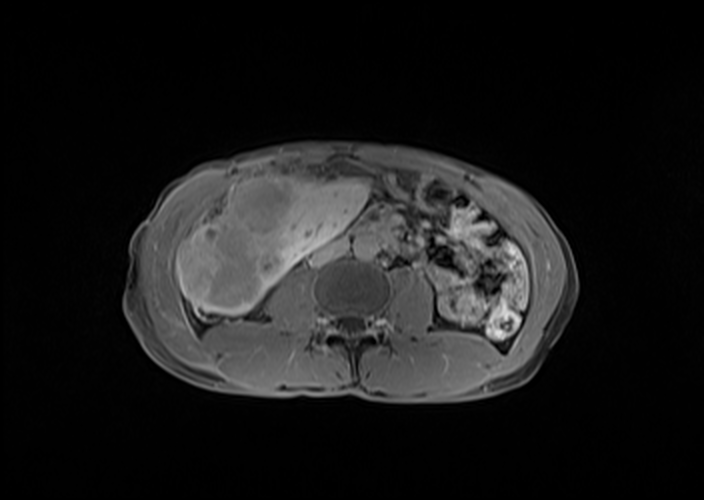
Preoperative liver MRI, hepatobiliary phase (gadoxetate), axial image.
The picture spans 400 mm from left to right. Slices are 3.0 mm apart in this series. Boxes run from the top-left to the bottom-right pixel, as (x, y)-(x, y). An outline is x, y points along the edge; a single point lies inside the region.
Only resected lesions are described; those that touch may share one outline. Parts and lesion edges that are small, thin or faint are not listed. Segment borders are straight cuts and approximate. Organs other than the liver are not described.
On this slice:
- Segment 4: outline (280, 178) (299, 184) (300, 188) (309, 188) (314, 184) (335, 184) (340, 180) (365, 180) (367, 197) (353, 221) (340, 229) (335, 237) (322, 243) (280, 185)
- Segment 5: outline (254, 172) (271, 172) (279, 176) (279, 185) (323, 244) (293, 267) (288, 267) (214, 217) (228, 205) (238, 184)
- Segment 6: outline (210, 218) (217, 218) (291, 268) (245, 313) (228, 315) (204, 309) (188, 301) (180, 289) (176, 277) (176, 252) (190, 230)
- Liver lesion: outline (266, 174) (299, 184) (299, 207) (285, 248) (287, 269) (251, 305) (241, 309) (218, 307) (184, 287) (178, 257) (180, 246) (222, 213) (244, 180); in segments 5 and 6; measuring 88 mm on this slice